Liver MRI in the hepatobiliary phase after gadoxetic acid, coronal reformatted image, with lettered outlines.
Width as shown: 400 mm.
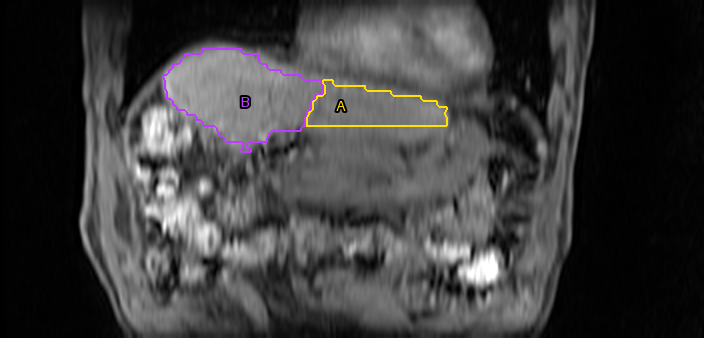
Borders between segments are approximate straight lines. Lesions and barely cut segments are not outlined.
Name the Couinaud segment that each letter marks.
A: segment II
B: segment IV